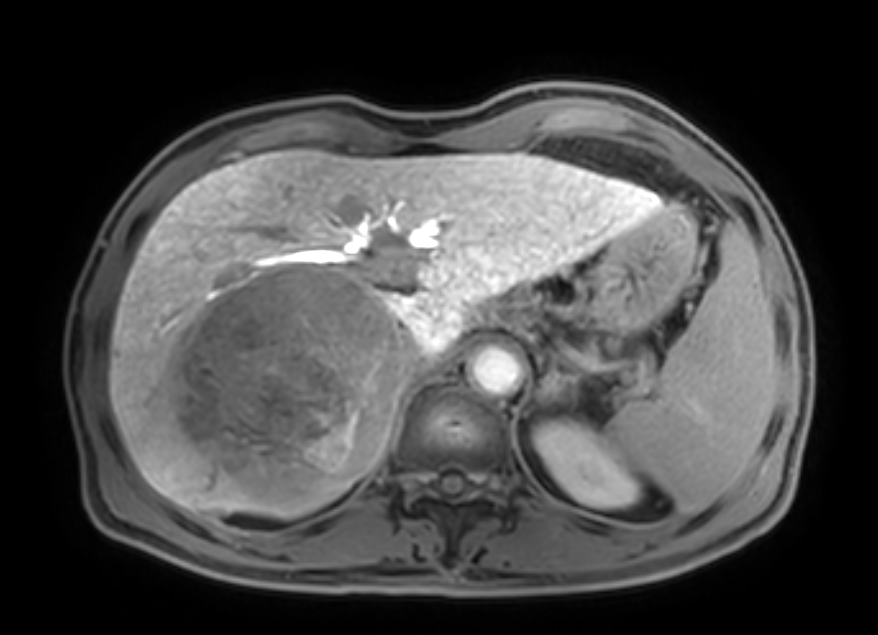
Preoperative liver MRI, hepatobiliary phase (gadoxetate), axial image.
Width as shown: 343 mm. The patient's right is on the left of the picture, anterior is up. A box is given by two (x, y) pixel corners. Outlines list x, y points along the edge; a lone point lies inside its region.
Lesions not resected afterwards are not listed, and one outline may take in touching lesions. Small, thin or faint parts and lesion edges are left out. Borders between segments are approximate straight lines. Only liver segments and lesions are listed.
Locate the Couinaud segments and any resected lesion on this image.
S1: (433, 315). S3 lies at (504, 217). S4 is seen at (315, 199). S5 lies at (186, 283). S6 lies at (273, 433). Lesion 1 lies at (174, 266)-(414, 514), located in S6 with extension into S5, measuring 98 mm on this slice. Lesion 2 is seen at (338, 197)-(363, 224), located in S4, 11 mm across on this slice, hypointense relative to the liver.